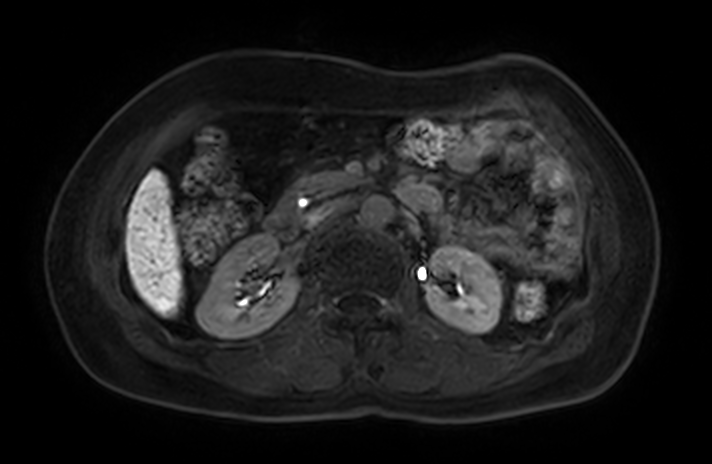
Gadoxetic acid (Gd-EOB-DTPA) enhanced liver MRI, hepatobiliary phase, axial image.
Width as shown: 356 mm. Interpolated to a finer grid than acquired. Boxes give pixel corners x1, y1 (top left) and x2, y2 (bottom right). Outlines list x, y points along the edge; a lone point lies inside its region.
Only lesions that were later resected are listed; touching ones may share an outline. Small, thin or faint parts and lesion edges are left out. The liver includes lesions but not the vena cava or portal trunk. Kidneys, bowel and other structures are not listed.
{"liver": "x1=128 y1=170 x2=179 y2=313", "right paraspinal muscle group (erector spinae)": "x1=208 y1=334 x2=357 y2=393", "left paraspinal muscle group (erector spinae)": "x1=374 y1=330 x2=521 y2=393"}